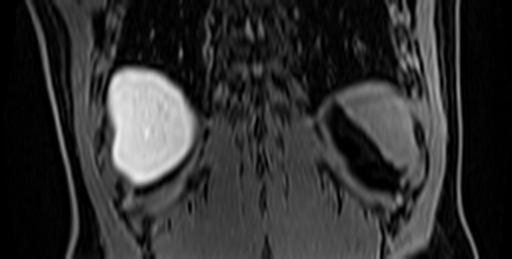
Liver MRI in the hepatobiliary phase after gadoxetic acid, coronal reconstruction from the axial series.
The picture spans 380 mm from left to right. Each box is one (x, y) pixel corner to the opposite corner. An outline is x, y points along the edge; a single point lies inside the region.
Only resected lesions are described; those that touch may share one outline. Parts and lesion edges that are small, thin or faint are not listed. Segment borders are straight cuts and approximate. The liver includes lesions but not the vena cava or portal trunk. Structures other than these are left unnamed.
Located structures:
- Liver: outline 124,69 166,73 163,83 179,86 179,95 189,102 189,120 195,122 195,128 187,130 195,134 187,138 191,148 178,149 177,164 146,185 121,177 122,171 108,160 122,154 112,148 116,138 108,130 116,126 106,120 110,102 104,94
- Spleen: outline 361,81 380,81 393,90 391,95 407,110 407,140 413,144 407,146 402,165 387,161 380,146 356,120 350,120 346,110 338,104 338,94
No lesion that was later resected is cut by this slice.